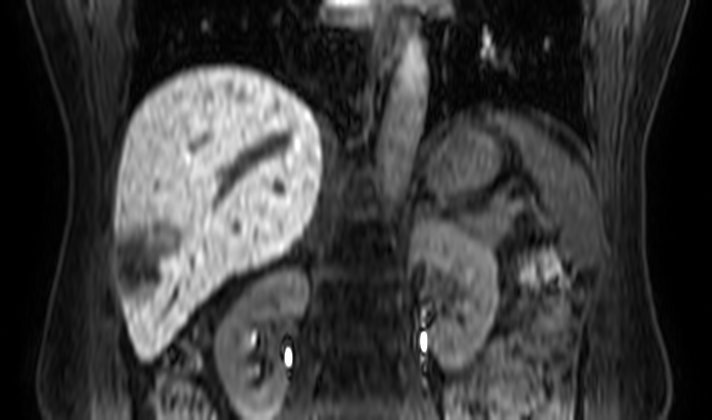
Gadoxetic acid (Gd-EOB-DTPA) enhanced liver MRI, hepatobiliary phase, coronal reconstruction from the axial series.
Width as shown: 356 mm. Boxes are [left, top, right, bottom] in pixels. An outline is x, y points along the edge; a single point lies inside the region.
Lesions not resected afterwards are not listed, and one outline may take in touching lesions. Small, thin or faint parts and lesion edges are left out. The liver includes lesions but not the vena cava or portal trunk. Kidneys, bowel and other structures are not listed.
The liver occupies outline 225,64 272,80 307,109 317,129 321,157 315,202 305,226 280,255 227,275 193,305 171,338 150,359 143,359 136,350 120,298 114,254 116,197 128,129 153,92 197,68 222,68. The spleen lies at outline 495,116 524,116 583,169 589,190 597,197 595,210 599,213 594,263 581,267 562,250 560,229 544,198 544,185 518,141 498,123 488,122. Lesion: outline 153,216 170,216 169,222 177,229 183,246 173,247 170,255 157,261 159,274 145,285 146,295 125,299 114,253 123,240 138,234 135,228 156,228 158,221, longest diameter 47 mm here, hypointense relative to the liver.